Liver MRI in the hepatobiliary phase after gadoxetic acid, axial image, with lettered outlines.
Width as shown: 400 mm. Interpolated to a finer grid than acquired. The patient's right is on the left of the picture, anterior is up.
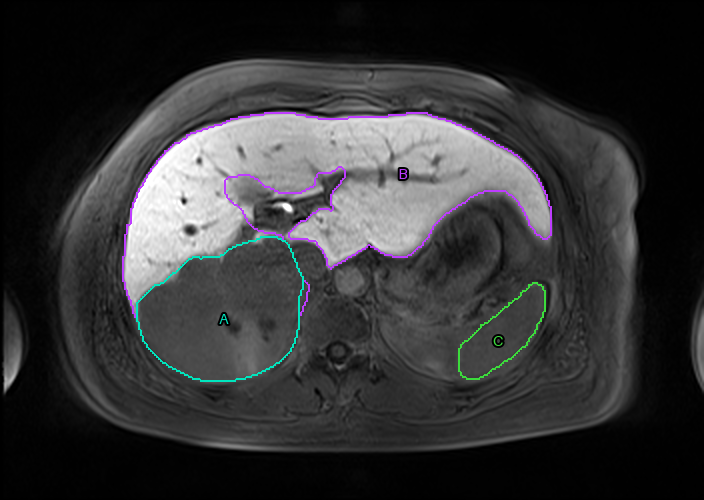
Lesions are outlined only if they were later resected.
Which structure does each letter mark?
A: hepatic lesion (later resected)
B: liver
C: spleen